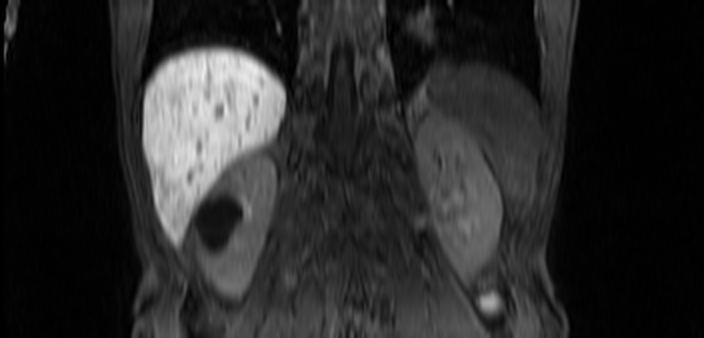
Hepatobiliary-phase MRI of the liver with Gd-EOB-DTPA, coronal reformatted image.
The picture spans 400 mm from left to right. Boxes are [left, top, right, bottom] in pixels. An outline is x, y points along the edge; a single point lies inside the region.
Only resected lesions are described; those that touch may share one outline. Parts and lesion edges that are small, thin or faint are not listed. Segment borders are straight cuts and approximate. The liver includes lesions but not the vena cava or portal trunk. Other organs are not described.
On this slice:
- Liver: [142, 48, 285, 247]
- Spleen: outline 463,69 486,69 527,96 537,122 532,179 508,178 500,149 492,146 492,133 480,120 466,120 458,110 436,104 430,80